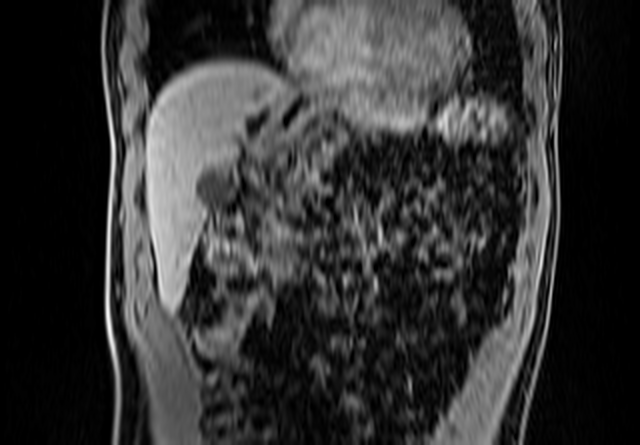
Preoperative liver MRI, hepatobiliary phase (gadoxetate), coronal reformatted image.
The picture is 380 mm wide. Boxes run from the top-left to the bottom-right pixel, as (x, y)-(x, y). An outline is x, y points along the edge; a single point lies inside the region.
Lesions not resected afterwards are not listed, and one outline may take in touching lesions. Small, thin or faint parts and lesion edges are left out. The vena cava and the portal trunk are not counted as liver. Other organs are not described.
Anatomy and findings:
- Liver: outline (216, 56) (243, 56) (270, 66) (287, 84) (279, 87) (274, 100) (249, 112) (237, 142) (237, 160) (207, 166) (195, 178) (193, 195) (207, 208) (207, 221) (191, 244) (179, 312) (167, 313) (146, 205) (146, 112) (177, 71)
- Focal liver lesion: (252, 81)-(269, 100); 14 mm across on this slice